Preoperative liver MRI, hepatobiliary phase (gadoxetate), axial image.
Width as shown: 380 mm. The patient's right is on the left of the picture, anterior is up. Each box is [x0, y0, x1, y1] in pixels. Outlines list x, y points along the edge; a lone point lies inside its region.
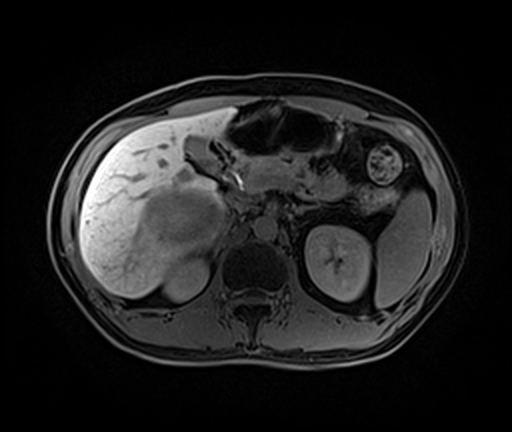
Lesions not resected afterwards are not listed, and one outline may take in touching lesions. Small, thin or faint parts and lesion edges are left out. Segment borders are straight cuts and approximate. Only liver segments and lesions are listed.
S4 occupies outline 222,108 233,108 235,111 227,120 223,131 219,135 216,135 215,137 188,135 188,132 186,131 186,128 180,118 197,116 198,114 205,114 206,112 213,112 214,110 221,110. S5 is seen at outline 178,118 187,132 183,140 183,159 198,176 209,178 215,184 215,191 223,200 221,215 86,197 98,166 122,138 144,126. S6 lies at outline 84,198 221,216 221,223 207,245 194,247 174,259 153,289 139,297 126,297 106,289 84,261 80,247 80,216. The hepatic lesion lies at outline 160,188 207,190 215,198 219,210 215,229 203,239 168,239 154,235 142,223 142,202, located in S5 and S6, 59 mm across on this slice, hypointense relative to the liver.